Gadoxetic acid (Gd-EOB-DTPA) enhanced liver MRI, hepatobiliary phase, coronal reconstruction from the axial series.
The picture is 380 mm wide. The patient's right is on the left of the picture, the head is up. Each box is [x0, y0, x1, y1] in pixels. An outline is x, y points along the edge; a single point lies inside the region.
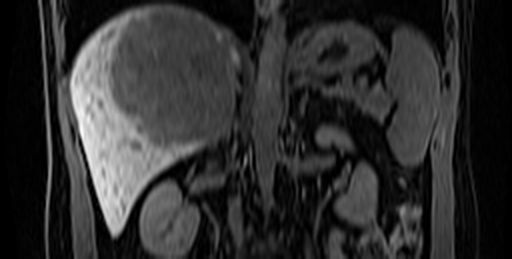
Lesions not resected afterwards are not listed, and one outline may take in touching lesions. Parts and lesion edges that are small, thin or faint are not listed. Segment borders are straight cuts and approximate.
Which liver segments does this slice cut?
Couinaud segments VI and VII.
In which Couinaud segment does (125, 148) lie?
Couinaud segment VI.
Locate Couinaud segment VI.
Outline 77,109 230,109 231,116 216,137 204,141 190,153 184,153 182,157 177,157 164,169 155,173 131,203 119,233 111,234 88,164 76,116.
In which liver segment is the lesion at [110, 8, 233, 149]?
Couinaud segment VII, extending into Couinaud segment VI.
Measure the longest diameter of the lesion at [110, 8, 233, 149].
About 112 mm.
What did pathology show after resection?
Hepatocellular carcinoma.